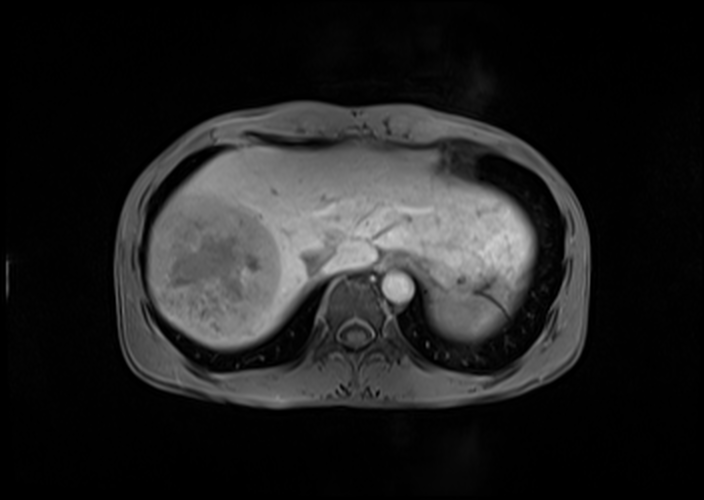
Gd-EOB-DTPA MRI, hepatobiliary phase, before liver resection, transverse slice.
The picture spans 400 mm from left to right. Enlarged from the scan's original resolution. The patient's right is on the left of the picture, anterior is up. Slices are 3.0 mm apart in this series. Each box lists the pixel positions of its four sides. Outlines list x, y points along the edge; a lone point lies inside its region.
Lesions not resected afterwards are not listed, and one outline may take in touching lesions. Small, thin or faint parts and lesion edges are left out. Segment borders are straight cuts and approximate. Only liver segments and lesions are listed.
{"segment I": "outline (342, 238) (367, 240) (374, 248) (377, 248) (377, 259) (369, 267) (342, 269) (339, 273) (332, 273) (331, 275) (316, 275) (316, 270) (332, 257) (332, 254) (336, 251) (338, 240)", "segment II": "outline (390, 168) (396, 176) (409, 176) (432, 190) (453, 196) (489, 226) (491, 247) (479, 258) (473, 273) (441, 261) (422, 259) (405, 247) (350, 237)", "segment IV": "outline (260, 148) (282, 152) (351, 152) (381, 160) (389, 169) (353, 226) (353, 233) (336, 239) (250, 153) (250, 150)", "segment VII": "outline (184, 190) (199, 192) (258, 228) (307, 252) (305, 283) (279, 321) (263, 335) (235, 349) (216, 349) (178, 327) (160, 311) (150, 289) (148, 256) (158, 222)", "segment VIII": "outline (224, 152) (249, 152) (337, 241) (304, 251) (199, 191) (186, 189) (190, 178)", "liver lesion": "outline (206, 200) (237, 208) (253, 218) (267, 232) (275, 250) (277, 285) (273, 293) (247, 321) (235, 327) (206, 327) (196, 323) (168, 299) (160, 281) (158, 254) (162, 226) (168, 214) (182, 204); in segment VII; 76 mm across on this slice; hypointense to the surrounding liver"}